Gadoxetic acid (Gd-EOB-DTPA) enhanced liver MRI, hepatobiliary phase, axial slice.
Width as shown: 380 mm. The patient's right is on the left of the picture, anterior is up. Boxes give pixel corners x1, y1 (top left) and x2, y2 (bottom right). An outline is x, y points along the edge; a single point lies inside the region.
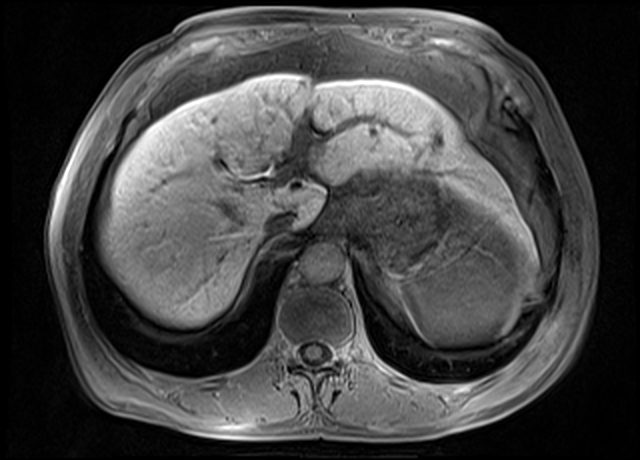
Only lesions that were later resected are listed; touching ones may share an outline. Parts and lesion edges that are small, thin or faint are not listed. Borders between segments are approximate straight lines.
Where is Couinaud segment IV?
Outline 268,74 307,76 311,80 311,107 293,124 287,147 273,159 260,163 216,94 250,78.
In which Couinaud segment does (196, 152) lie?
Couinaud segment VIII.
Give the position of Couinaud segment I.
x1=272 y1=180 x2=325 y2=227.
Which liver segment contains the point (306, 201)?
Couinaud segment I.
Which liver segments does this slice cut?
Couinaud segments I, III, IV, VII and VIII.